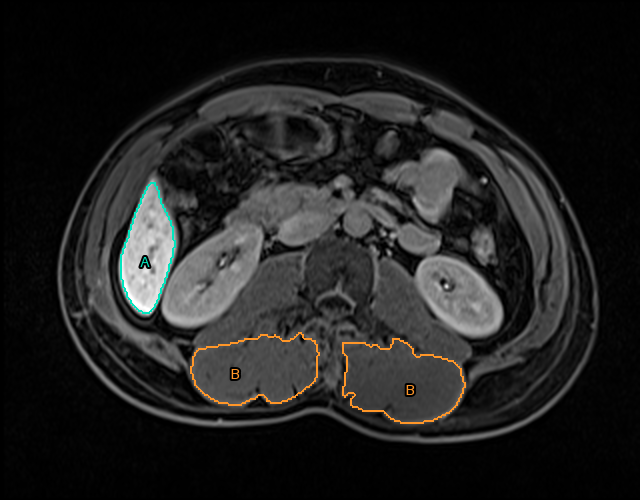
Gd-EOB-DTPA MRI, hepatobiliary phase, before liver resection, transverse slice, with lettered outlines.
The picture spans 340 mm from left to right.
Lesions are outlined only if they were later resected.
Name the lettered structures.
A: liver
B: back muscle group (paraspinal)